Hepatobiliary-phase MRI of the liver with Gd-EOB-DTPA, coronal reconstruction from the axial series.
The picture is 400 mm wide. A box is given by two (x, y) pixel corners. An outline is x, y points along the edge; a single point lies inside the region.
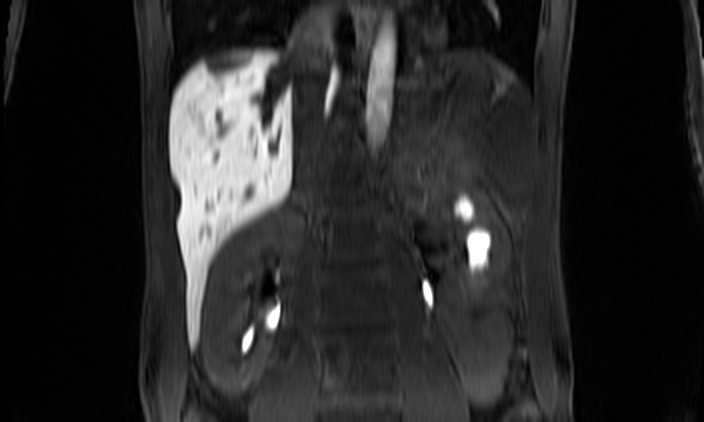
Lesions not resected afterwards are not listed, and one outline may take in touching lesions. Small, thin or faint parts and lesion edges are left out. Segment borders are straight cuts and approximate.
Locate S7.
Outline (215, 47) (221, 53) (285, 54) (281, 61) (285, 69) (291, 69) (293, 85) (291, 173) (172, 173) (168, 149) (176, 85) (182, 83) (182, 75) (193, 63) (200, 63).
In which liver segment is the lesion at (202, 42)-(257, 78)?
S7 with extension into S8.
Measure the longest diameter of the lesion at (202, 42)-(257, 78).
About 32 mm.
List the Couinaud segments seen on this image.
S1, S6, S7 and S8.
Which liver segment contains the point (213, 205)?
S6.